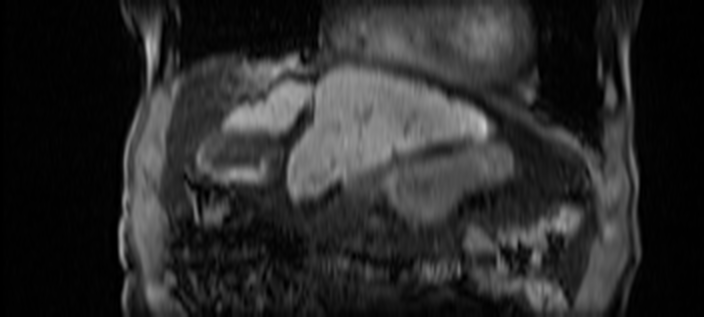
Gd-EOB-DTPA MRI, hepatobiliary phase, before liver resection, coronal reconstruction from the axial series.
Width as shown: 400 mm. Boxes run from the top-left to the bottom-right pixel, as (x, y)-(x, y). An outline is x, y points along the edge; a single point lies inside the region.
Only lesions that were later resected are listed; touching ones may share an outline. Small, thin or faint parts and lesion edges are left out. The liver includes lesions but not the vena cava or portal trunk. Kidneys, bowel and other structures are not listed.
{"liver": "outline (345, 63) (437, 85) (448, 100) (462, 100) (478, 111) (485, 130) (391, 152) (372, 168) (335, 173) (313, 191) (316, 200) (293, 200) (288, 165) (314, 125) (316, 101) (307, 99) (286, 131) (225, 131) (226, 122) (237, 106) (258, 106) (278, 85) (314, 90) (331, 69)"}
This slice passes through no resected lesion.